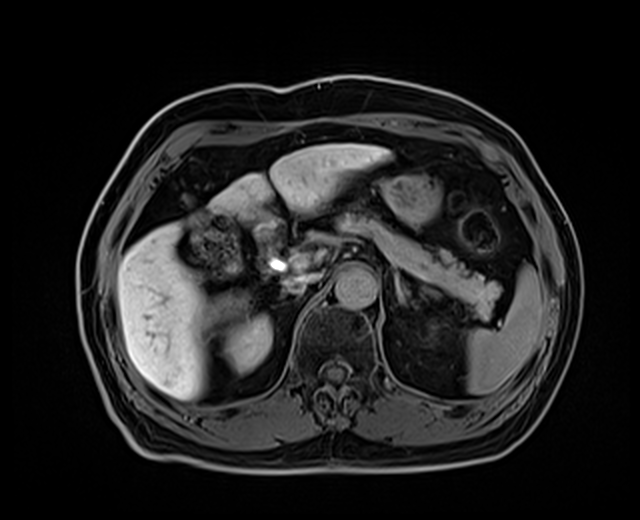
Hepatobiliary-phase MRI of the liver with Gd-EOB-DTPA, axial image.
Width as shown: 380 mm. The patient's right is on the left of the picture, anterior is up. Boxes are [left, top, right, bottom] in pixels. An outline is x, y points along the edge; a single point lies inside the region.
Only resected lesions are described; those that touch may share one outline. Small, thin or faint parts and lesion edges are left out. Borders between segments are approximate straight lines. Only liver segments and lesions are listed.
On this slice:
- Segment III: (306, 177)
- Segment IV: (245, 197)
- Segment V: (150, 275)
- Segment VI: (163, 341)
No resected lesion lies on this slice.